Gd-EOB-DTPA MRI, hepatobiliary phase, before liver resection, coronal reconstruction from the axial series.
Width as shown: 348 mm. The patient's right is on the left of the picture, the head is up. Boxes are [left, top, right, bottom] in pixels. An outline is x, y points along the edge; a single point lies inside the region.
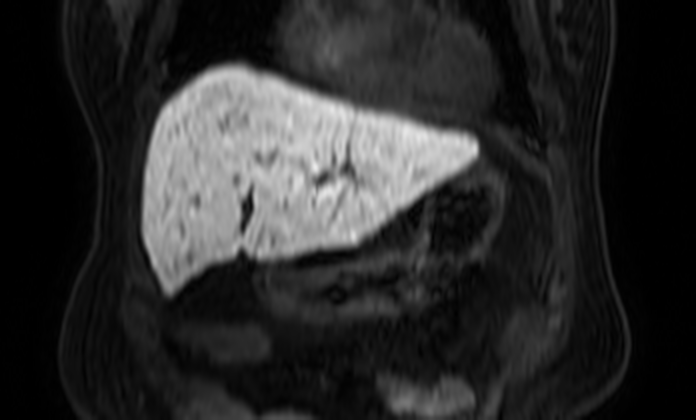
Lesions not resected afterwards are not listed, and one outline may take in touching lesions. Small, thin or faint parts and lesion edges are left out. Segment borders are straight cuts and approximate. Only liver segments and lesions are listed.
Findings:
- Couinaud segment II: outline 312,96 342,100 373,112 394,112 429,128 464,132 475,141 477,150 472,159 286,159 290,145 312,122
- Couinaud segment III: outline 286,160 469,162 433,183 426,195 417,195 389,215 383,221 388,227 377,227 354,243 311,247 282,259 249,259 242,247 242,237 252,214 252,189
- Couinaud segment IV: outline 229,64 278,76 310,92 311,122 289,145 285,162 263,175 243,197 241,254 203,267 172,295 165,295 148,252 178,240 180,229 162,189 144,178 148,153 168,105 195,80
- Couinaud segment V: outline 146,180 161,189 161,198 177,217 179,229 178,239 152,251 148,251 142,242 144,237 140,226 144,214 142,193
No lesion that was later resected is cut by this slice.